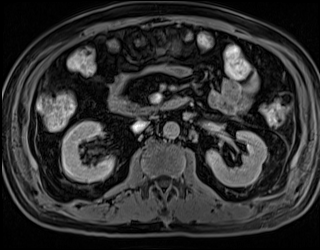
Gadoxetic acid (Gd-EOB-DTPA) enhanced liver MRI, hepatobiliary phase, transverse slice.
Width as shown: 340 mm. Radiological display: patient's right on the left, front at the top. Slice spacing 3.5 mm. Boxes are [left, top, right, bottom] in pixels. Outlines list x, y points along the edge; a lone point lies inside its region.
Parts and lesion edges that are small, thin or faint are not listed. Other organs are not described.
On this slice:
- Right paraspinal muscle group (erector spinae): outline 136,191 140,193 143,199 151,193 160,202 154,217 146,221 131,219 124,222 111,222 83,217 77,213 78,209 86,206 107,204 110,207 119,197 128,196
- Left paraspinal muscle group (erector spinae): outline 194,191 212,198 217,207 220,207 224,202 248,205 254,210 250,215 245,217 230,217 214,221 198,221 195,219 181,221 170,213 168,202 177,193 184,198 187,192